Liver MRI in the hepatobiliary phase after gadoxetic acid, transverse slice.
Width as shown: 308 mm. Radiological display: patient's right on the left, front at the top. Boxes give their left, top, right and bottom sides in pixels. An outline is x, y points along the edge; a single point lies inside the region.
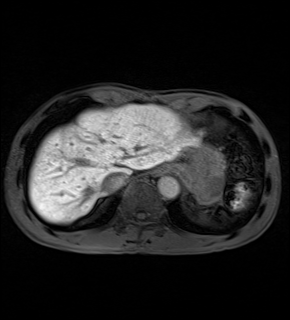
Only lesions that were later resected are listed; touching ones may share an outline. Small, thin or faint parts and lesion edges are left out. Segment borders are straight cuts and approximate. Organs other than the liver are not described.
Couinaud segment I lies at outline (114, 166) (123, 166) (124, 167) (127, 167) (131, 170) (131, 172) (129, 174) (127, 174) (123, 172) (119, 172) (118, 171) (110, 171) (110, 169). Couinaud segment II: outline (130, 104) (151, 104) (169, 110) (177, 116) (194, 136) (198, 138) (197, 144) (184, 146) (173, 158) (164, 160) (147, 168) (137, 169) (115, 164) (92, 111) (113, 110). Couinaud segment IV occupies outline (89, 111) (91, 111) (95, 119) (115, 165) (109, 170) (41, 148) (44, 141) (52, 133) (63, 127) (75, 124) (82, 114). Couinaud segment VII is seen at outline (95, 188) (100, 188) (103, 192) (106, 193) (105, 195) (99, 196) (86, 213) (68, 222) (54, 222) (46, 219) (36, 210) (31, 199) (32, 197). Couinaud segment VIII lies at outline (40, 149) (68, 159) (81, 161) (106, 169) (109, 172) (103, 178) (100, 187) (31, 197) (31, 172).
No resected lesion lies on this slice.